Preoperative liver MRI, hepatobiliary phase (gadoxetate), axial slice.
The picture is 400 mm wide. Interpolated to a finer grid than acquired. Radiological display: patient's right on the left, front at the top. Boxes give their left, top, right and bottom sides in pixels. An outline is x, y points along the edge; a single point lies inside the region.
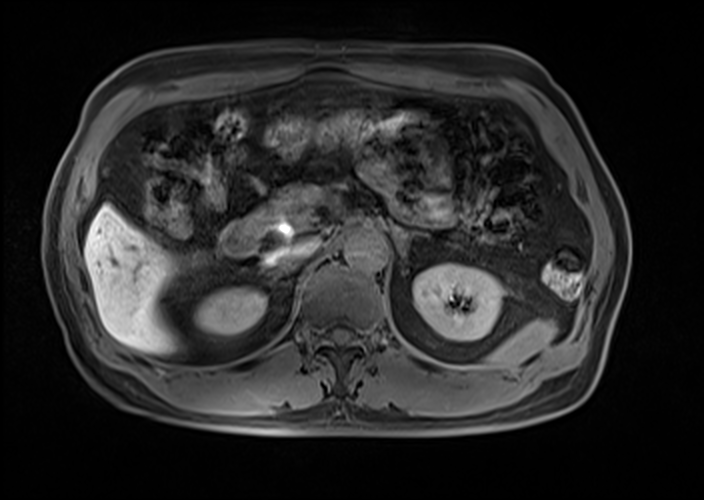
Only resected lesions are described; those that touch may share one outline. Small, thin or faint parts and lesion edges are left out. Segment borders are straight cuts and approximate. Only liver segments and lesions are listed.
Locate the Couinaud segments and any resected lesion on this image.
Segment 5 lies at (124, 266). Segment 6: (136, 324).
No resected lesion lies on this slice.